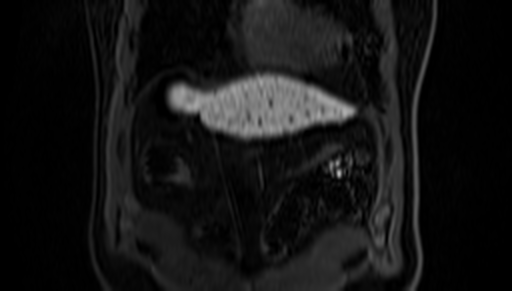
Hepatobiliary-phase MRI of the liver with Gd-EOB-DTPA, coronal reconstruction from the axial series.
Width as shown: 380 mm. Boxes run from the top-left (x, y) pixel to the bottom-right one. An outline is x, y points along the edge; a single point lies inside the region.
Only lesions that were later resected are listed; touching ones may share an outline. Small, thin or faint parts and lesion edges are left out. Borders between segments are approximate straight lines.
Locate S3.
(196, 97) to (353, 136).
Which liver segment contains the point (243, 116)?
S3.
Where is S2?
(212, 73) to (325, 96).
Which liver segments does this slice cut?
S2, S3 and S4.
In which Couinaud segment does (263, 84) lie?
S2.